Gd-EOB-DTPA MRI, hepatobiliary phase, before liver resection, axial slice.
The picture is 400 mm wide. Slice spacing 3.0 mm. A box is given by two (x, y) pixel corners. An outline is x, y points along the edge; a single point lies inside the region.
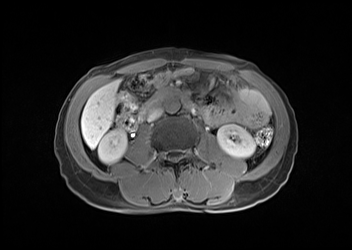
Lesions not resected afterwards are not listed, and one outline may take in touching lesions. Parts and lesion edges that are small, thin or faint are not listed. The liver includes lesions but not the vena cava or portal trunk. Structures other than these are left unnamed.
Liver: outline (116, 79) (122, 79) (122, 80) (115, 92) (111, 125) (98, 140) (95, 148) (91, 149) (82, 136) (82, 112) (92, 94). The right paraspinal muscle group occupies (121, 171)-(173, 204). The left paraspinal muscle group lies at (179, 169)-(232, 203).
No lesion that was later resected is cut by this slice.